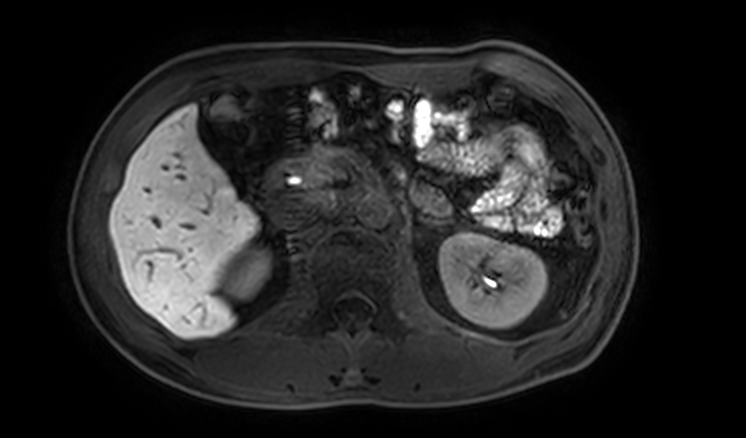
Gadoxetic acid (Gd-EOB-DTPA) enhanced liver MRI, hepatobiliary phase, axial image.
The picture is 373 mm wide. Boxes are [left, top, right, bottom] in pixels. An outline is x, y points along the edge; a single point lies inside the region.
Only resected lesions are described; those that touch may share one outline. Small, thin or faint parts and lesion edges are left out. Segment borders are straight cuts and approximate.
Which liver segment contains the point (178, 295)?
S6.
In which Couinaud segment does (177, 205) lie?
S5.
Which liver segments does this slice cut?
S4, S5 and S6.